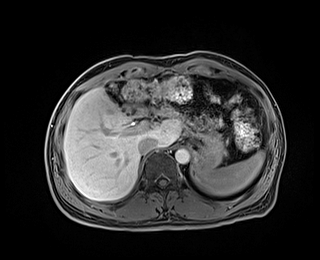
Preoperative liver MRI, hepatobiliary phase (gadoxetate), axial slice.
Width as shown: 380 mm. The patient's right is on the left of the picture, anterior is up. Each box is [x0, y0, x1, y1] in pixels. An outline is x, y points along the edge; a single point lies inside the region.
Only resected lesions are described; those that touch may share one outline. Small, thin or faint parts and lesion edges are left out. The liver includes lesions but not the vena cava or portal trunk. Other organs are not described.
Located structures:
- Liver: outline 98,88 102,88 121,110 127,120 126,123 133,130 149,131 165,118 176,117 180,120 179,135 167,146 158,147 158,141 153,137 139,140 139,159 134,183 128,192 117,199 87,198 75,186 67,171 64,135 71,111 79,98
- Spleen: outline 259,152 263,153 263,160 256,171 245,182 234,188 224,191 217,190 205,185 196,176 197,174 205,171 215,171 223,169 231,164 235,165 238,162 250,159
No lesion that was later resected is cut by this slice.